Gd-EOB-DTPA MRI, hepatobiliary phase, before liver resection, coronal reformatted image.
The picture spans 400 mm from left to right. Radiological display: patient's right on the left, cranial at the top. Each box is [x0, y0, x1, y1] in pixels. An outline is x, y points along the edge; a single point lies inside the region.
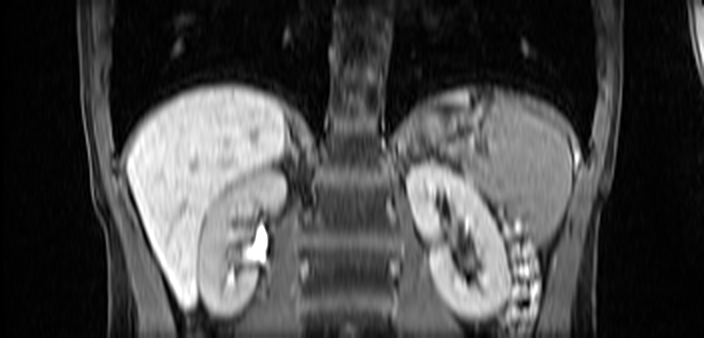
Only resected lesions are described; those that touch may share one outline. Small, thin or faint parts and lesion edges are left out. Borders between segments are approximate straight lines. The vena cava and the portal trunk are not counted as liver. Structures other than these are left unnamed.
{"liver": "outline 198,85 243,85 245,90 278,100 277,109 285,117 285,135 281,157 275,157 270,168 247,173 244,179 230,179 207,207 195,249 195,289 199,294 192,311 181,311 140,215 128,178 128,154 136,133 148,125 149,116 160,111 167,100 188,95", "spleen": "outline 499,100 520,100 527,111 556,127 569,149 569,194 557,212 557,220 546,242 539,242 524,217 511,210 504,200 497,200 490,194 474,172 476,159 488,151 484,146 484,133"}